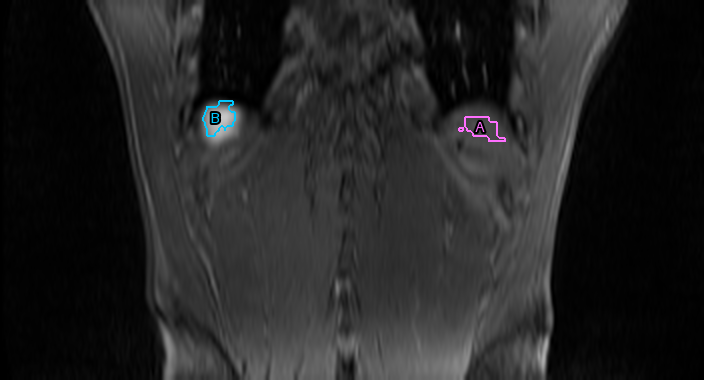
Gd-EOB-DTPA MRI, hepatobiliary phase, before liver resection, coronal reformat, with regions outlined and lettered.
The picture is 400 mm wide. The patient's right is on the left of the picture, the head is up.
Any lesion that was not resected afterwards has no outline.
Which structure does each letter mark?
A: spleen
B: liver